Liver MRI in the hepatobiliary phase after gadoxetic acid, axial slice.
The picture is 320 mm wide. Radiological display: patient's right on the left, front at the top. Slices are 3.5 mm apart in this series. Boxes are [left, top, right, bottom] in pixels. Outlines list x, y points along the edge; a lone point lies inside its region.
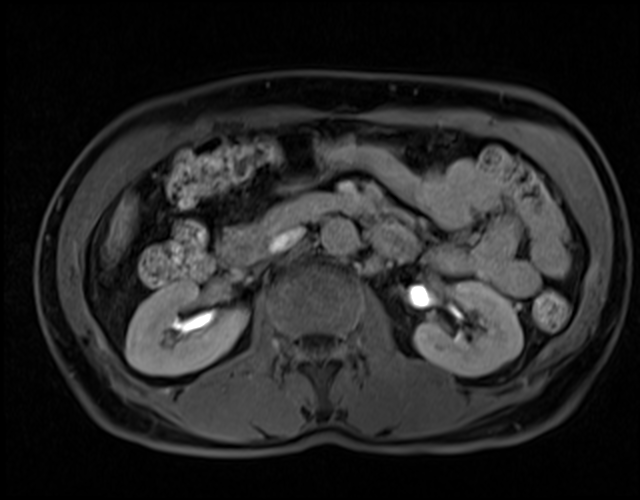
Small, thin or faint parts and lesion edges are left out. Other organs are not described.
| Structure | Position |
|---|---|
| right paraspinal musculature | [182, 374, 319, 441] |
| left paraspinal musculature | [332, 372, 465, 435] |